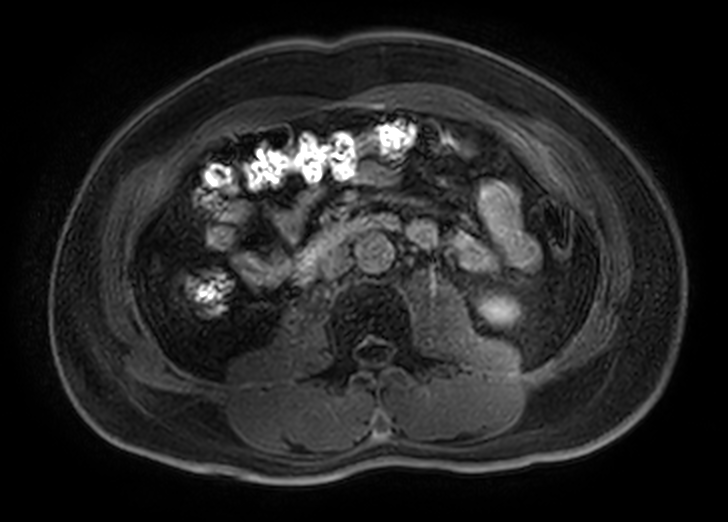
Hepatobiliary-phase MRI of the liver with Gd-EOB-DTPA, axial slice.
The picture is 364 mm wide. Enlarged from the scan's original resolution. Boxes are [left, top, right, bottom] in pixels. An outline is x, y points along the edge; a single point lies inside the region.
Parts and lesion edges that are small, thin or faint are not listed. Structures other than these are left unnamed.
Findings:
- Right paraspinal muscle group (erector spinae): [226, 388, 373, 453]
- Left paraspinal muscle group (erector spinae): [384, 370, 523, 439]